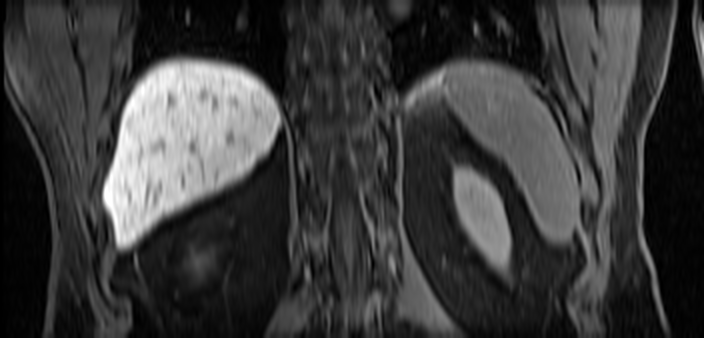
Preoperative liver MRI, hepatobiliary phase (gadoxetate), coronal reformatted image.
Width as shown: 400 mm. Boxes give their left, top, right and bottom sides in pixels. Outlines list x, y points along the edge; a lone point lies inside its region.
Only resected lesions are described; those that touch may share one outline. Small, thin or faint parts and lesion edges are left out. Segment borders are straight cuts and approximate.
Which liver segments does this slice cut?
Segments 6 and 7.
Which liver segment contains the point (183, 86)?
Segment 7.